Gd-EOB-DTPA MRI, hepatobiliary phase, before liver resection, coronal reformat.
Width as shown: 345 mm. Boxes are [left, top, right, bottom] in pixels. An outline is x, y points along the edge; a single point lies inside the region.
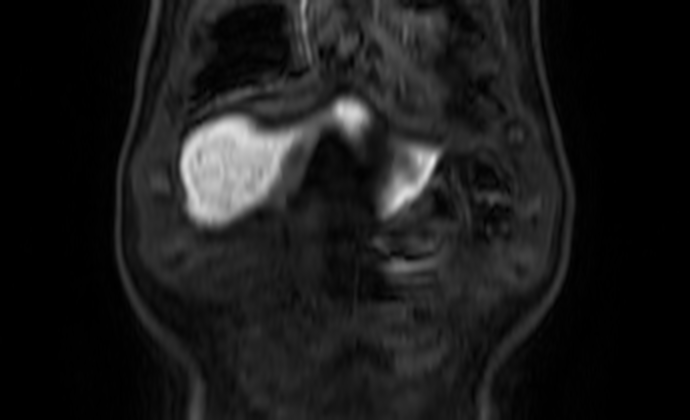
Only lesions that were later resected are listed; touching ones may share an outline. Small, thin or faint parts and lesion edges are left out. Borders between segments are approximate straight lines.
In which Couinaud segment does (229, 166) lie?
S4.
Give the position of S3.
Outline 411,148 424,148 427,152 432,152 433,162 427,174 419,181 419,186 411,198 392,211 387,211 384,206 384,193 397,172 408,170 410,166 408,153.
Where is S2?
Outline 343,100 352,100 358,104 367,117 358,131 347,131 340,123 330,118 336,105.
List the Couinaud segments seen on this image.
S2, S3 and S4.